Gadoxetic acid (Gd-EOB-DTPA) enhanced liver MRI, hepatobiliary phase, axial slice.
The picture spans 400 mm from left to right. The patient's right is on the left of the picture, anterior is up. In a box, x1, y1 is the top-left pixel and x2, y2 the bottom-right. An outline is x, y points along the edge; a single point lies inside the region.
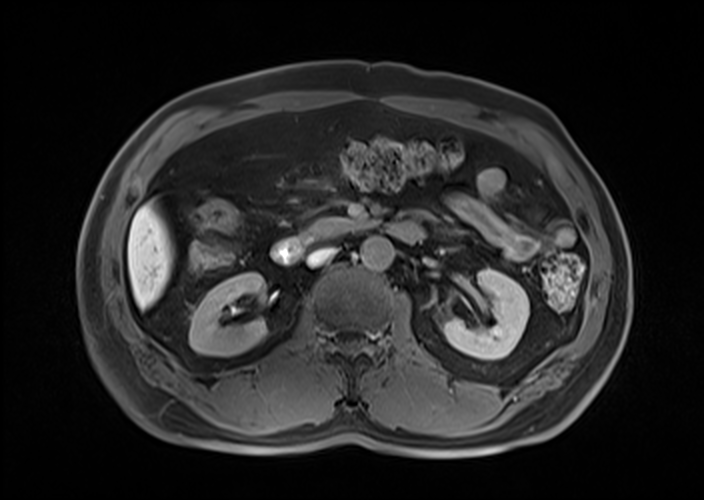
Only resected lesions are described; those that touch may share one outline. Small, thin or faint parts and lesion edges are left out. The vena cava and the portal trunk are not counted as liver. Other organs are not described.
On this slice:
- Liver: x1=128 y1=202 x2=169 y2=309
- Right back muscle group (paraspinal): x1=208 y1=356 x2=341 y2=429
- Left back muscle group (paraspinal): x1=360 y1=362 x2=499 y2=431